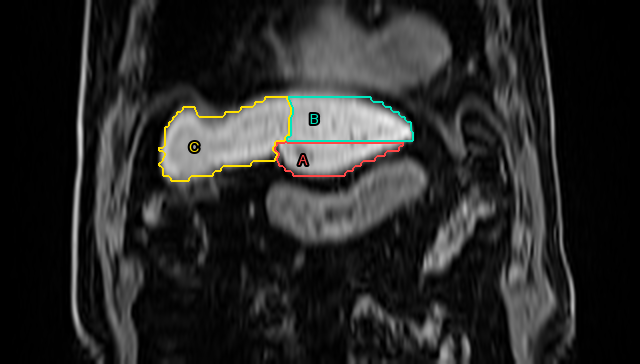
Hepatobiliary-phase MRI of the liver with Gd-EOB-DTPA, coronal reconstruction from the axial series, with lettered outlines.
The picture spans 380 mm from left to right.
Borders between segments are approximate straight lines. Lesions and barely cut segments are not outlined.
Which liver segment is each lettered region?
A: segment III
B: segment II
C: segment IV